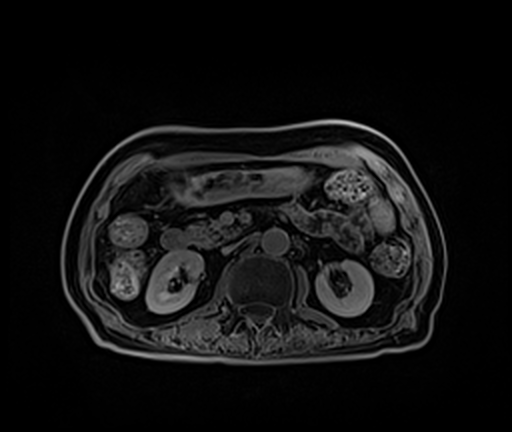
Hepatobiliary-phase MRI of the liver with Gd-EOB-DTPA, transverse slice.
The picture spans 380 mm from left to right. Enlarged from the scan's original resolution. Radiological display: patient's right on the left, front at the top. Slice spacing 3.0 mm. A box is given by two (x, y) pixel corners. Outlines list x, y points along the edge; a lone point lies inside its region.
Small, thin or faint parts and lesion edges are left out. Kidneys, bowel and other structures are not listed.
Right back muscle group (paraspinal): (152, 318)-(247, 351). Left back muscle group (paraspinal): (264, 324)-(359, 351).